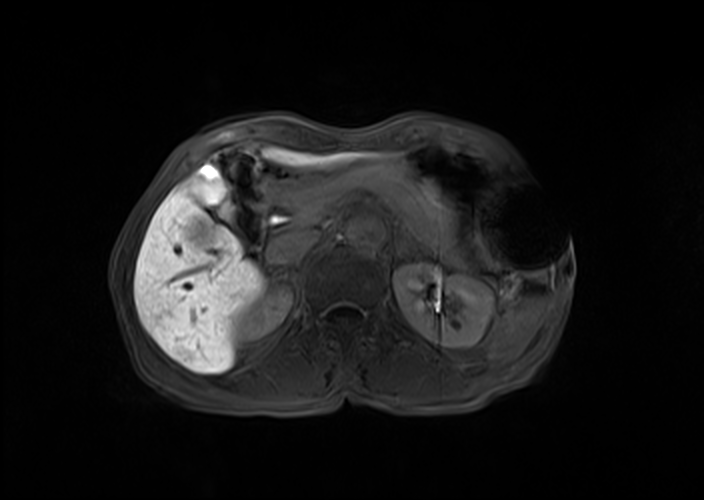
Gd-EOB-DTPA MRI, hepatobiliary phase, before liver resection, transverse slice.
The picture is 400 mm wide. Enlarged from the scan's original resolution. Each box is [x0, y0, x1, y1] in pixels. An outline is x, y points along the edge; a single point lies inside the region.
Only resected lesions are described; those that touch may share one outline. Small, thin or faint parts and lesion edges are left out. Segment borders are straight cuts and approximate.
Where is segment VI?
Outline 252,266 265,276 265,289 235,328 231,346 233,361 227,369 204,373 186,367 162,349 146,331 138,313 136,290 235,274.
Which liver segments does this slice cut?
Segments III, V and VI.
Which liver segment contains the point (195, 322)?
Segment VI.